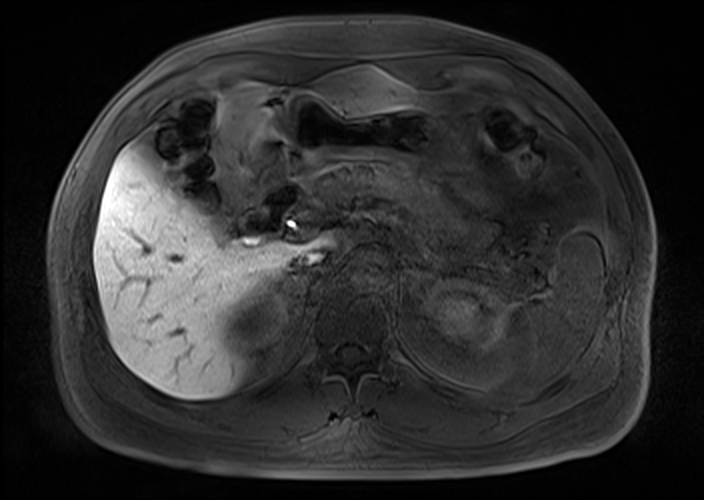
Hepatobiliary-phase MRI of the liver with Gd-EOB-DTPA, axial slice.
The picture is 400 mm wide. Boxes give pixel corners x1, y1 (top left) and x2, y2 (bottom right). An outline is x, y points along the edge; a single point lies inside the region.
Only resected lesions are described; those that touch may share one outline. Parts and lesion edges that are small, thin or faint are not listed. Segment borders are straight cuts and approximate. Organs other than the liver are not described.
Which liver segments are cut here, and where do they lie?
Segment I occupies outline 324,232 331,232 333,234 333,239 337,242 335,247 318,247 317,249 306,249 304,247 308,242 315,240. Segment V lies at outline 130,146 139,148 159,177 209,220 222,246 257,248 266,242 281,242 303,249 261,283 106,325 94,271 96,218 110,168 116,156. Segment VI is seen at outline 256,284 225,318 225,337 245,366 243,377 227,393 207,399 182,399 166,393 128,367 110,341 108,326.
No resected lesion lies on this slice.